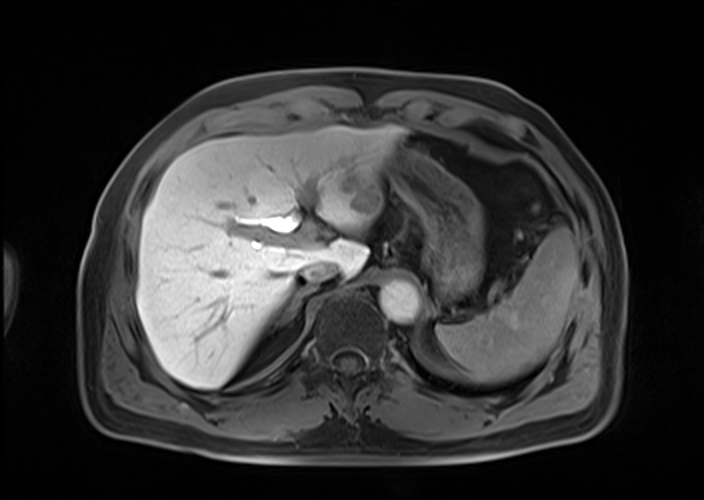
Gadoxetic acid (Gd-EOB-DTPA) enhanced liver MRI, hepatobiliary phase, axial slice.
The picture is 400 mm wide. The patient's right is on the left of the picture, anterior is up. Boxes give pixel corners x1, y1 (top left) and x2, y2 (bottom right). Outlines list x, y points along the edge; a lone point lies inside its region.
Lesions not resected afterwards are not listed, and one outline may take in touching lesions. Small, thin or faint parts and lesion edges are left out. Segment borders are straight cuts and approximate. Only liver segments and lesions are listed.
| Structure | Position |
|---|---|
| S1 | (350, 257) |
| S3 | (346, 162) |
| S4 | (274, 172) |
| S7 | (199, 326) |
| S8 | (198, 222) |
| focal liver lesion | x1=340 y1=170 x2=381 y2=213; located in S3; measuring 30 mm on this slice; darker than the surrounding parenchyma |